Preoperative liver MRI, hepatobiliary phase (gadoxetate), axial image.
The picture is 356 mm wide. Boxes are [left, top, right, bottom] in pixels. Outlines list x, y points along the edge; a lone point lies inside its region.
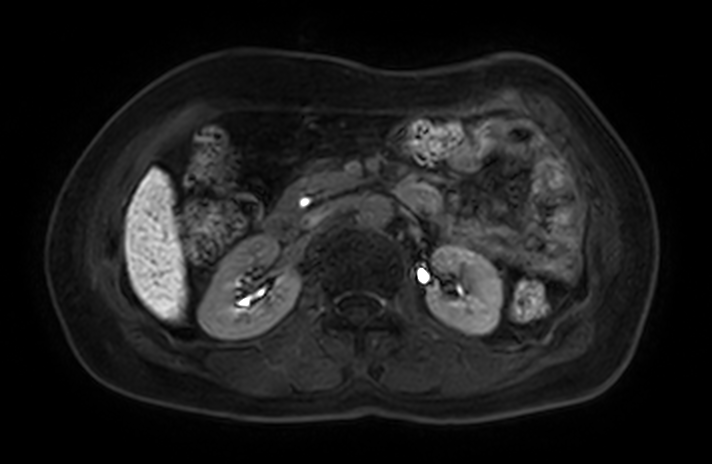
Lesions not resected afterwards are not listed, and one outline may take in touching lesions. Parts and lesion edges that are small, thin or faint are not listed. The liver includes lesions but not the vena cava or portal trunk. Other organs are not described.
The liver lies at outline 150,170 159,170 165,176 171,192 171,219 183,286 183,301 175,317 162,317 144,301 128,267 128,210. The right back muscle group (paraspinal) lies at outline 304,334 353,342 357,359 345,368 341,385 323,391 298,389 281,395 256,395 234,387 204,365 210,352 259,348 272,340. The left back muscle group (paraspinal) occupies outline 414,330 429,330 442,340 464,346 513,352 521,356 521,361 509,375 453,395 446,395 441,385 419,391 392,389 386,383 388,368 374,359 376,340 380,336 399,338 415,334.
No lesion that was later resected is cut by this slice.